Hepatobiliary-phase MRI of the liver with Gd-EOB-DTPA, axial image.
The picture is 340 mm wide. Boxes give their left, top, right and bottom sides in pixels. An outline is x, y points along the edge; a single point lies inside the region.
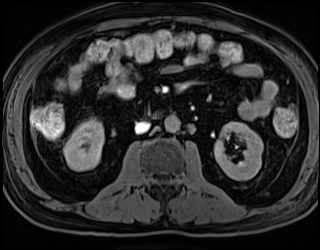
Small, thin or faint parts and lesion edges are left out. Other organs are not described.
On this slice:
- Right paraspinal muscle group (erector spinae): left=86, top=191, right=159, bottom=222
- Left paraspinal muscle group (erector spinae): left=169, top=191, right=243, bottom=222